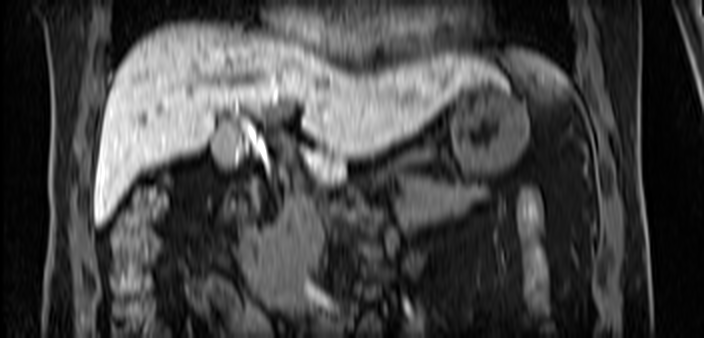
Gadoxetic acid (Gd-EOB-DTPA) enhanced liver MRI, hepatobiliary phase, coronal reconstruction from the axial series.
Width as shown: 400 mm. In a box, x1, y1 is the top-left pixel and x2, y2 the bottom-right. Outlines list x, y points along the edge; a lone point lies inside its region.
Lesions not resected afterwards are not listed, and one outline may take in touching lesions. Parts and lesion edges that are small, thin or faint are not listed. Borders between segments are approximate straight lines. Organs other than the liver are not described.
Segment I is seen at x1=300 y1=147 x2=347 y2=184. Segment II is seen at x1=302 y1=53 x2=511 y2=116. Segment III: x1=300 y1=116 x2=433 y2=158. Segment IV is seen at outline 276,37 296,42 299,48 307,48 309,53 320,53 323,67 306,105 249,110 256,91 274,83. Segment V lies at outline 105,116 212,116 215,130 207,133 198,152 181,152 168,163 159,163 130,179 109,220 95,226 94,170. Segment VIII is seen at x1=106 y1=21 x2=275 y2=115.
This slice passes through no resected lesion.